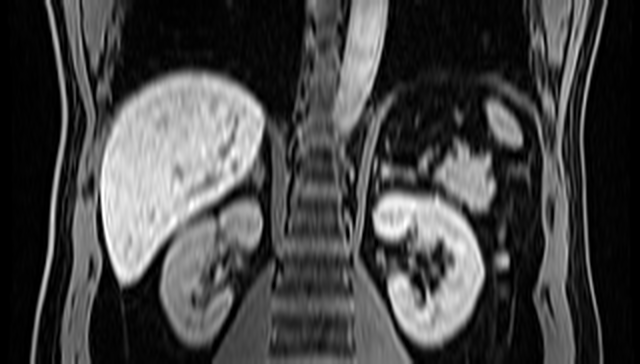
Preoperative liver MRI, hepatobiliary phase (gadoxetate), coronal reformatted image.
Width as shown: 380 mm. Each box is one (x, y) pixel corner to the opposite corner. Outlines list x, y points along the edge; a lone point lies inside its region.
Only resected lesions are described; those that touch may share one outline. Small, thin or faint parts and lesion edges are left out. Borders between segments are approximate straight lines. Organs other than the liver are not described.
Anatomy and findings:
- S6: outline 103,161 251,162 251,165 214,201 199,206 185,221 177,221 139,276 132,282 121,282 108,251 102,221 100,183
- S7: outline 171,71 210,71 213,76 224,76 227,81 234,81 253,97 261,107 263,130 252,161 104,160 110,155 112,142 120,135 120,122 132,114 130,97 151,81 168,76
- S8: outline 125,101 131,102 131,114 127,117 126,120 121,120 119,122 117,127 119,135 117,135 115,140 111,142 111,150 107,156 106,147 112,135 112,127 114,122 118,119
This slice passes through no resected lesion.